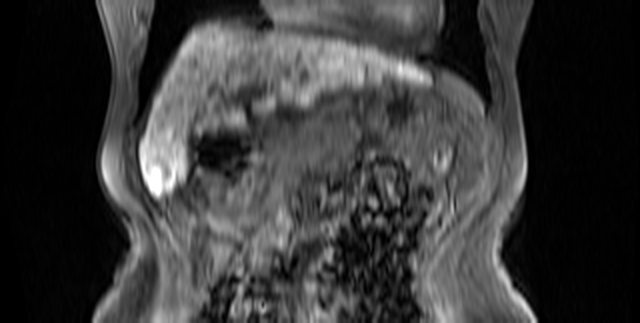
Liver MRI in the hepatobiliary phase after gadoxetic acid, coronal reformatted image.
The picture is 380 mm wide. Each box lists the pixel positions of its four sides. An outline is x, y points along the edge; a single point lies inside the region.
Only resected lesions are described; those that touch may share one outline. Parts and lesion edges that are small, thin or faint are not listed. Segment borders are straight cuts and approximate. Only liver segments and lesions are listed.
Couinaud segment II: left=284, top=30, right=433, bottom=85. Couinaud segment III: left=266, top=85, right=335, bottom=110. Couinaud segment IV is seen at outline (213, 20) (234, 20) (245, 30) (278, 30) (281, 35) (289, 36) (289, 84) (241, 85) (238, 90) (233, 90) (227, 99) (239, 112) (234, 125) (204, 125) (202, 112) (212, 79). Couinaud segment V occupies left=140, top=116, right=203, bottom=191. Couinaud segment VIII: left=152, top=25, right=211, bottom=115.